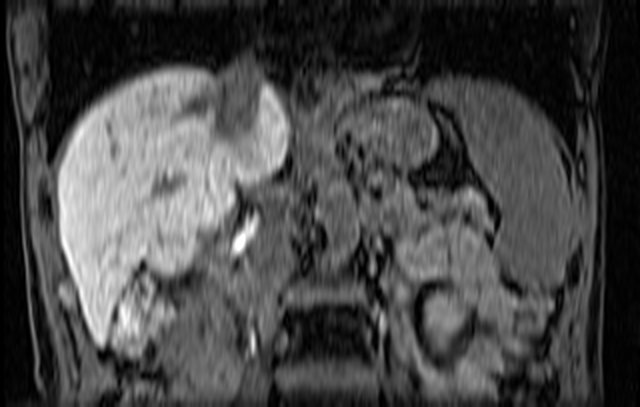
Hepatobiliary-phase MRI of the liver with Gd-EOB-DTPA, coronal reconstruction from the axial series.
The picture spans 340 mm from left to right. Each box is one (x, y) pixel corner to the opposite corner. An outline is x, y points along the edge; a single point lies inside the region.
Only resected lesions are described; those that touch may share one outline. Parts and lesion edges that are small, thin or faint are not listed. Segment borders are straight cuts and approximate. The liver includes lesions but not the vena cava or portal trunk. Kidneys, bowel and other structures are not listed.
The liver occupies outline 163,68 207,74 213,89 201,105 215,114 225,147 250,134 262,86 270,85 289,125 285,156 256,186 233,180 225,213 214,225 190,236 167,236 147,250 115,295 105,349 98,349 60,235 60,165 76,125 95,102. The spleen lies at outline 447,85 512,90 541,120 553,142 563,202 573,216 563,238 558,282 523,282 496,247 508,224 506,204 476,168 468,125 454,106 440,100.